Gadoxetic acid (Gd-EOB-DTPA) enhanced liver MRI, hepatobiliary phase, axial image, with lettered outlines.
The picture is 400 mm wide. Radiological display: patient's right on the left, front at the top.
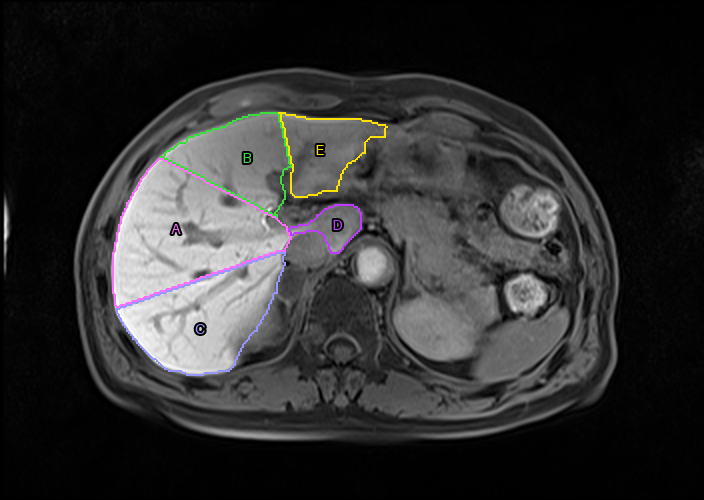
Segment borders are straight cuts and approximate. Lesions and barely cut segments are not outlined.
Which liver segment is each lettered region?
A: segment 8
B: segment 4
C: segment 7
D: segment 1
E: segment 3